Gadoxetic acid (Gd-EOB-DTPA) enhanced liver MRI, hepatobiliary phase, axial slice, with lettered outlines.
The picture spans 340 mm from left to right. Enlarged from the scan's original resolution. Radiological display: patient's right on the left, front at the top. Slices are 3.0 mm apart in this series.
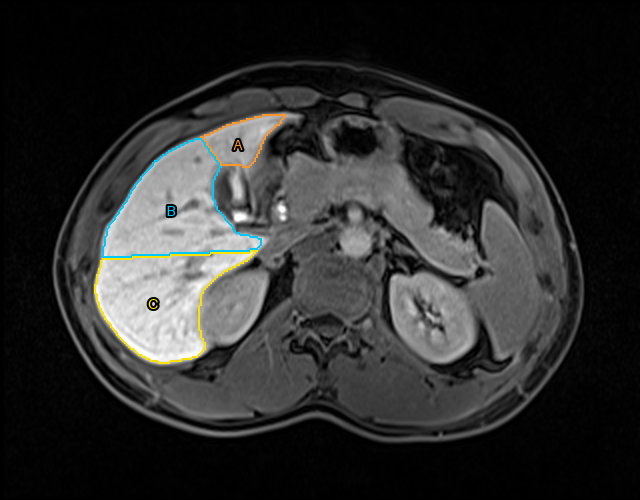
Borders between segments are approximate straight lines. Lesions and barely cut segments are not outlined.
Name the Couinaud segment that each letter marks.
A: Couinaud segment IV
B: Couinaud segment V
C: Couinaud segment VI